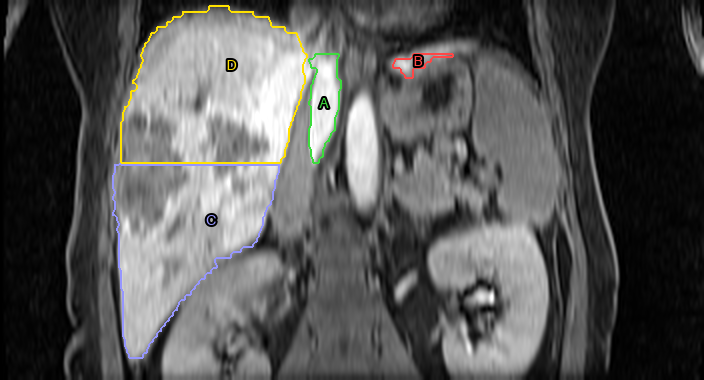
Gd-EOB-DTPA MRI, hepatobiliary phase, before liver resection, coronal reformat, with lettered outlines.
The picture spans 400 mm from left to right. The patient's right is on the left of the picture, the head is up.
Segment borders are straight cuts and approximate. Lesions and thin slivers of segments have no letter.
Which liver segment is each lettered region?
A: segment I
B: segment II
C: segment V
D: segment VIII